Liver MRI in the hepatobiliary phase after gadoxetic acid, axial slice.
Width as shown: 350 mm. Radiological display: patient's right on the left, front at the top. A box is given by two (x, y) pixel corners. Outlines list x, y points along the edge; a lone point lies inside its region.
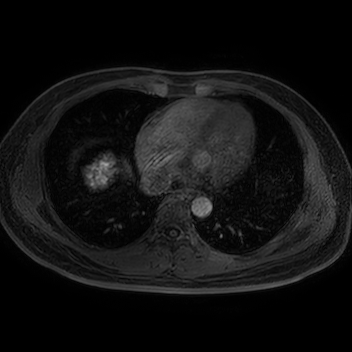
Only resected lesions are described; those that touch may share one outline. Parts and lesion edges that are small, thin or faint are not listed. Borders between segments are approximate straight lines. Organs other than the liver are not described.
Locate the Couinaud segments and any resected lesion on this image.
Couinaud segment IV is seen at outline (104, 156) (111, 157) (115, 161) (116, 165) (117, 166) (117, 173) (116, 175) (112, 174) (100, 168) (98, 168) (94, 165) (91, 165) (96, 160). Couinaud segment VIII lies at outline (90, 166) (94, 166) (116, 176) (108, 185) (100, 188) (91, 188) (85, 180) (86, 170).
No lesion that was later resected is cut by this slice.